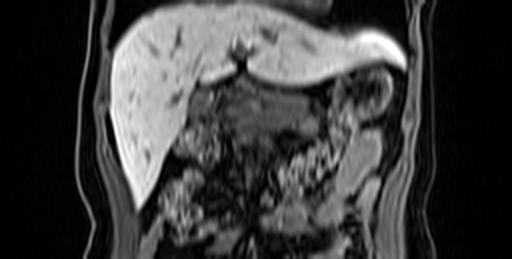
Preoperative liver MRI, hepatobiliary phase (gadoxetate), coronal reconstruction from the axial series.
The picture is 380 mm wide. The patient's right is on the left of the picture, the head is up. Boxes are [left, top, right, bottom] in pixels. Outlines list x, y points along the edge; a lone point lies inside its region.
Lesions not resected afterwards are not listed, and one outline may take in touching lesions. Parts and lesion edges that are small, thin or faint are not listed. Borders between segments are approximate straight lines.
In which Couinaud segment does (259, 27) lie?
Segment II.
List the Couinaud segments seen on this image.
Segments II, III, IV, V and VIII.